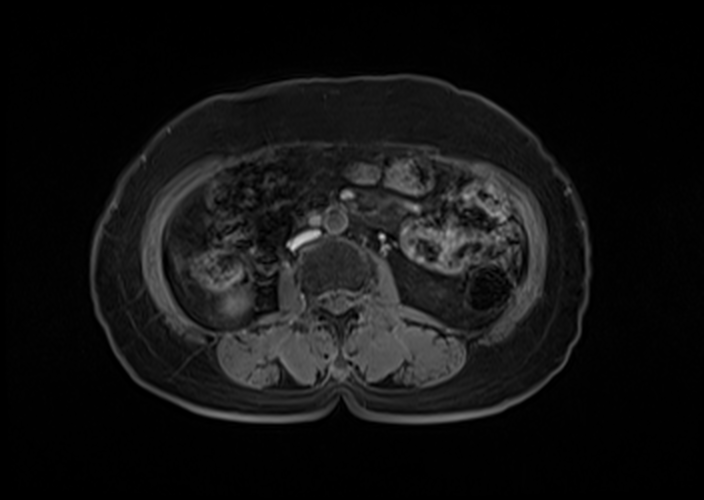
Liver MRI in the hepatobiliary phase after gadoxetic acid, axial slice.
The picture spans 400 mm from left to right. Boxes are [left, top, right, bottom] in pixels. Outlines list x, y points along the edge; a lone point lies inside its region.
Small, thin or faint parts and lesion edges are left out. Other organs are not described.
On this slice:
- Right paraspinal muscle group: [220, 328, 333, 387]
- Left paraspinal muscle group: [350, 314, 463, 385]